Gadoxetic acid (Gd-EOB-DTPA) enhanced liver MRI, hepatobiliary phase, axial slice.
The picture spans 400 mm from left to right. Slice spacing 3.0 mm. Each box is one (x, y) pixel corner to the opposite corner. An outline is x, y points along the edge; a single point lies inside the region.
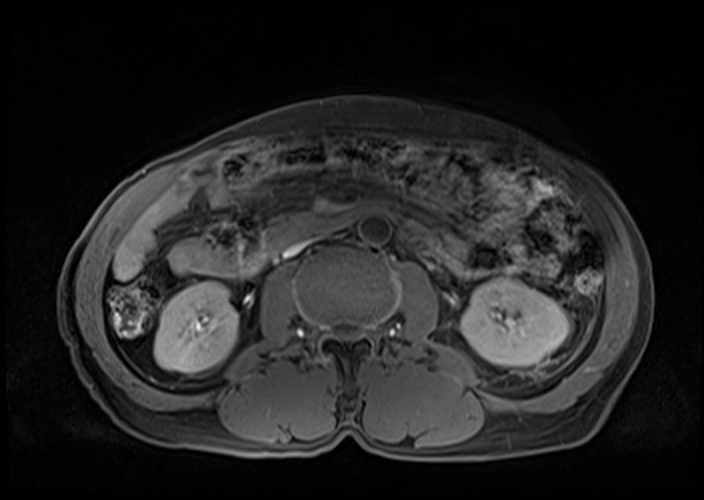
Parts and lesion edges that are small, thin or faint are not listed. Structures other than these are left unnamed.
The right back muscle group (paraspinal) is seen at outline 278,362 289,362 298,372 321,368 324,364 333,368 335,407 333,425 327,431 315,437 296,437 288,433 283,441 248,441 228,427 222,417 226,398. Left back muscle group (paraspinal): outline 406,362 443,374 469,392 481,406 479,427 461,441 443,445 422,445 415,435 401,441 376,437 364,419 362,368 377,364 391,374.